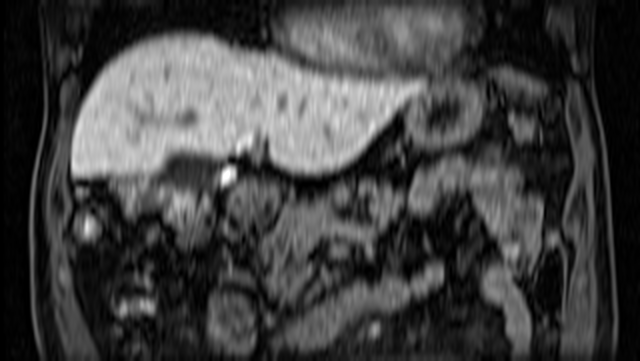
Liver MRI in the hepatobiliary phase after gadoxetic acid, coronal reformatted image.
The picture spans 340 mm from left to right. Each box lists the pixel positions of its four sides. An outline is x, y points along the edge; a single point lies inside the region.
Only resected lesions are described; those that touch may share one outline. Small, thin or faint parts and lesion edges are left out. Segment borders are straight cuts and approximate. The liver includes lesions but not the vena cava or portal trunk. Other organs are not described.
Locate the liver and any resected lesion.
The liver occupies outline (157, 34) (202, 34) (305, 68) (427, 83) (420, 95) (407, 95) (395, 108) (393, 122) (371, 136) (359, 162) (347, 163) (338, 174) (275, 168) (266, 162) (268, 142) (255, 140) (229, 151) (224, 163) (216, 162) (214, 151) (179, 146) (156, 174) (72, 179) (70, 142) (86, 91) (113, 56).
No lesion that was later resected is cut by this slice.